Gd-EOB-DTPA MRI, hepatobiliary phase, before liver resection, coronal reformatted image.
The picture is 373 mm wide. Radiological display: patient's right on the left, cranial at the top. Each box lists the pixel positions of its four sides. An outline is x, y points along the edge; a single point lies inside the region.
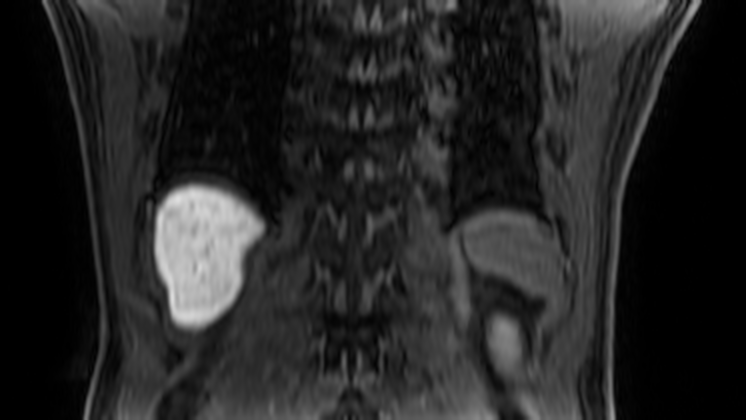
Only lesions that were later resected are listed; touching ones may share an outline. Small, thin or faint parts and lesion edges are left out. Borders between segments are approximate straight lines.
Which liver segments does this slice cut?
Couinaud segments VI and VII.
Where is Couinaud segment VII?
Outline (165, 192) (228, 192) (211, 198) (246, 200) (243, 206) (255, 211) (160, 211).
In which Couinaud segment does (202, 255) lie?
Couinaud segment VI.
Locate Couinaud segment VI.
Outline (160, 212) (261, 213) (253, 226) (265, 234) (247, 249) (243, 290) (235, 293) (241, 298) (196, 335) (176, 330) (164, 294) (168, 281) (154, 274) (152, 241).